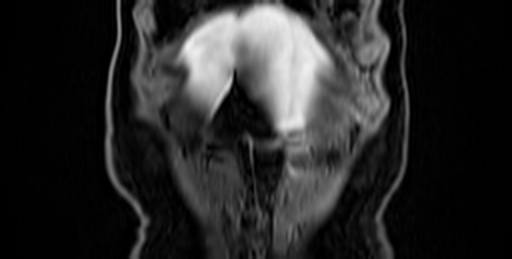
Preoperative liver MRI, hepatobiliary phase (gadoxetate), coronal reformatted image.
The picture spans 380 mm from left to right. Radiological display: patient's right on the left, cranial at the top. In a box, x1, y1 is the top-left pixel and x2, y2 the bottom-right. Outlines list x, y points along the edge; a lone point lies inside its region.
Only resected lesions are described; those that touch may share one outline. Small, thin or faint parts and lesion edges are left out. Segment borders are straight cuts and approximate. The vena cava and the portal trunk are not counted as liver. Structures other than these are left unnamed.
The liver lies at outline 257,4 276,4 288,16 300,20 327,57 327,67 317,74 317,91 305,120 291,128 280,128 268,102 256,95 248,63 251,48 245,49 231,69 229,87 213,108 199,100 188,87 190,74 182,59 182,49 188,37 213,16 221,16 223,12 241,16.